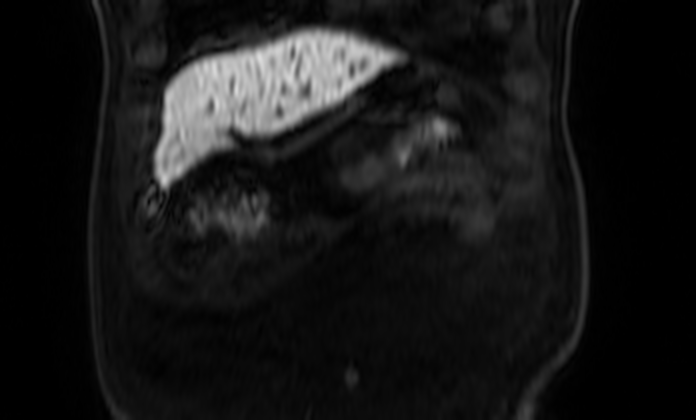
Gadoxetic acid (Gd-EOB-DTPA) enhanced liver MRI, hepatobiliary phase, coronal reformatted image.
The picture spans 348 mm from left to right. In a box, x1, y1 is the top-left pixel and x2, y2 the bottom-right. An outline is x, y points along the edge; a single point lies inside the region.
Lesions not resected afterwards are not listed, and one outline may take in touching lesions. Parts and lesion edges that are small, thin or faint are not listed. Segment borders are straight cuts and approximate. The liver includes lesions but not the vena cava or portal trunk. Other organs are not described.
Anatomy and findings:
- Liver: outline 333,24 360,28 403,58 392,67 379,67 336,107 315,111 317,118 304,127 276,135 237,131 230,151 213,151 181,167 178,179 156,178 160,173 154,165 160,161 154,157 166,126 164,89 188,70 191,60 200,60 207,52 274,40 285,28
No resected lesion lies on this slice.